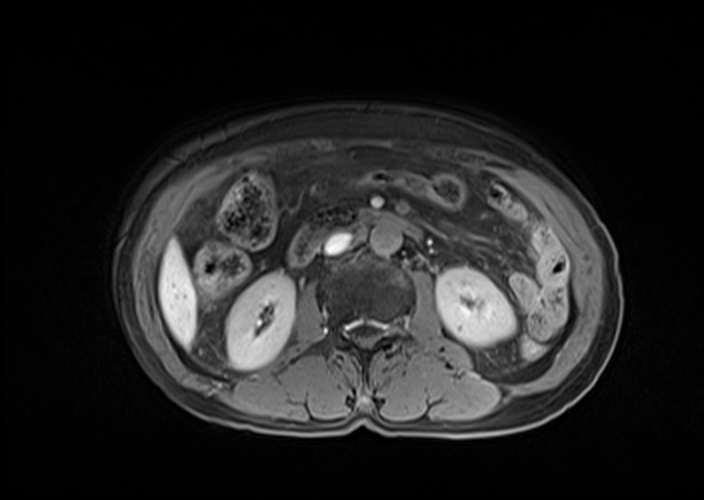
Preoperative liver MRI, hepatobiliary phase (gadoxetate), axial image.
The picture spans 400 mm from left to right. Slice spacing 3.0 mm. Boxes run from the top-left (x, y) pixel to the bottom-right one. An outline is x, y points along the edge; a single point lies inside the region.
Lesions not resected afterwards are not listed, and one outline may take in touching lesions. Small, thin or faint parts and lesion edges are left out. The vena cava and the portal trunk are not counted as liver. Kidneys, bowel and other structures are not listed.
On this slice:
- Liver: outline 172,242 181,252 195,298 195,329 187,343 182,343 172,331 160,297 164,256
- Right back muscle group (paraspinal): outline 308,358 323,358 328,362 341,360 353,366 355,381 343,400 345,411 341,415 306,415 303,419 280,417 252,411 234,399 234,390 240,384 275,378
- Left back muscle group (paraspinal): outline 412,354 433,356 454,378 473,374 497,392 495,401 471,417 438,419 430,417 429,407 415,419 386,417 372,370 380,360